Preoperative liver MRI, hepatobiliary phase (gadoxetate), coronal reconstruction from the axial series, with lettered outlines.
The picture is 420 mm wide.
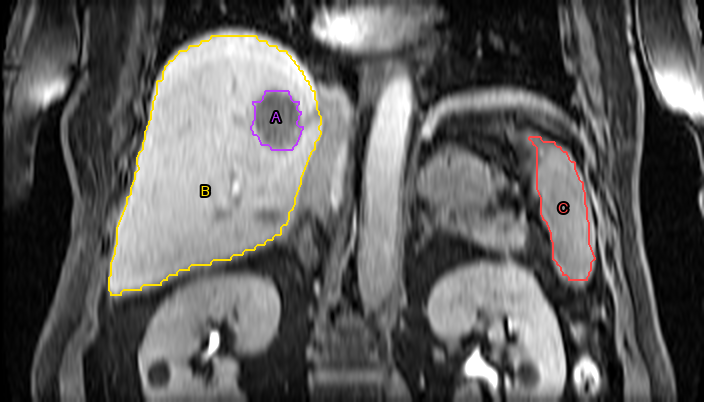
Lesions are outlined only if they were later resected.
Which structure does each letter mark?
A: focal liver lesion (later resected)
B: liver
C: spleen